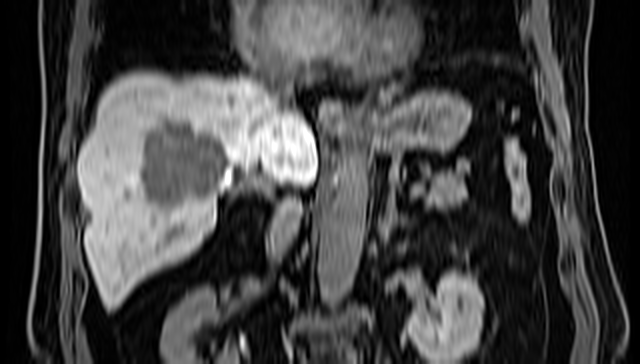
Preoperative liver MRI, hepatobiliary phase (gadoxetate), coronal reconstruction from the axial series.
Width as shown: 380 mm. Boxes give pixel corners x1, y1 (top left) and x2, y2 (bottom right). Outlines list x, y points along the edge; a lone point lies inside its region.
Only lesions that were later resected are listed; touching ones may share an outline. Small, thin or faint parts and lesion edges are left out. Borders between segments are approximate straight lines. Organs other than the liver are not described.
{"segment I": "outline 281,111 300,111 313,132 319,160 317,175 310,186 299,186 296,181 277,181 274,176 264,176 260,171 262,163 258,158 270,150 274,135 270,122", "segment V": "x1=78 y1=167 x2=263 y2=312", "segment VIII": "x1=78 y1=71 x2=271 y2=166", "lesion": "x1=140 y1=121 x2=231 y2=216; in segments V and VIII; 60 mm across on this slice; hypointense relative to the liver"}